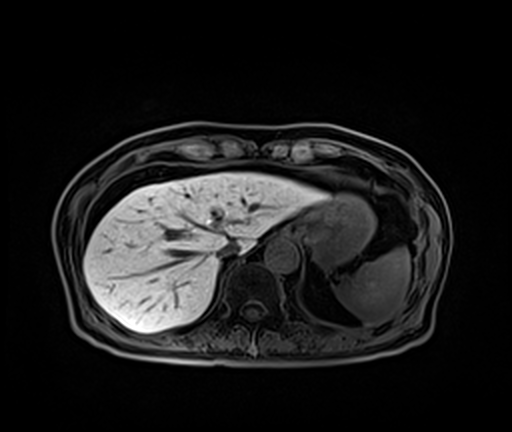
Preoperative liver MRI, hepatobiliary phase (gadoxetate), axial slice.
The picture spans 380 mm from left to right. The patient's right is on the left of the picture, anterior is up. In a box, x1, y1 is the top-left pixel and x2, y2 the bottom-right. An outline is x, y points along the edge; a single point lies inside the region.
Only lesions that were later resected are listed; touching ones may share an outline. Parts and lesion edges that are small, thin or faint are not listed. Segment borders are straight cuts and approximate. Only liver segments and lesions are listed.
Couinaud segment I: outline 234,236 251,236 252,238 255,238 255,245 251,249 248,249 242,253. Couinaud segment II occupies outline 228,172 253,172 291,180 323,192 325,199 294,211 274,223 259,237 232,235 214,179 214,174. Couinaud segment IV: outline 208,174 213,174 231,235 222,235 213,227 198,223 146,187. Couinaud segment VII occupies outline 86,252 215,254 219,265 211,297 205,309 195,319 157,331 136,331 124,325 96,301 84,273. Couinaud segment VIII: outline 140,188 147,188 163,198 168,204 195,220 200,228 225,236 225,245 215,253 86,251 90,238 102,218 120,200.